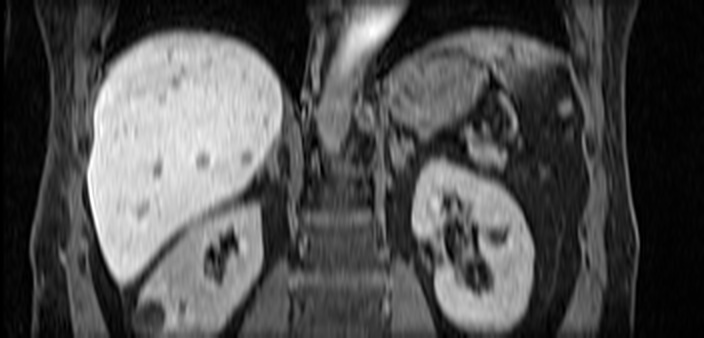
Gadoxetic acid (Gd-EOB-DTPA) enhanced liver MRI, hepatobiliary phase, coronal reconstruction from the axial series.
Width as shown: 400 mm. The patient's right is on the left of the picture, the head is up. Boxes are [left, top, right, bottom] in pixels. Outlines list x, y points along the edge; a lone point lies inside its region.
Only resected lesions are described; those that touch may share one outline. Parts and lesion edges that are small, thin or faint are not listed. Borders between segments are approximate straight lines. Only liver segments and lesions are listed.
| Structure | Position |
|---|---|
| segment 6 | outline 94,127 277,127 277,130 261,162 237,194 227,194 224,200 177,226 171,236 159,244 157,252 151,254 131,283 121,284 114,278 104,257 90,204 88,170 96,135 |
| segment 7 | outline 157,32 212,32 215,37 228,37 231,42 242,42 245,48 251,48 267,64 279,85 279,125 94,126 94,112 103,89 122,88 126,70 130,67 130,48 147,37 154,37 |
| segment 8 | outline 123,53 127,53 129,67 125,70 125,77 121,88 105,89 104,85 110,70 114,67 114,64 118,61 |